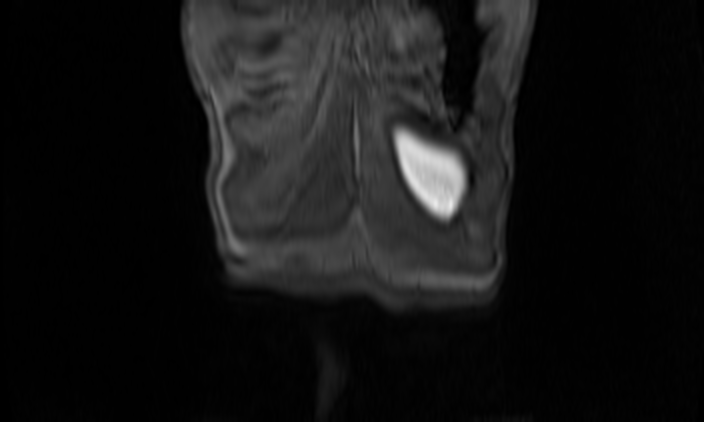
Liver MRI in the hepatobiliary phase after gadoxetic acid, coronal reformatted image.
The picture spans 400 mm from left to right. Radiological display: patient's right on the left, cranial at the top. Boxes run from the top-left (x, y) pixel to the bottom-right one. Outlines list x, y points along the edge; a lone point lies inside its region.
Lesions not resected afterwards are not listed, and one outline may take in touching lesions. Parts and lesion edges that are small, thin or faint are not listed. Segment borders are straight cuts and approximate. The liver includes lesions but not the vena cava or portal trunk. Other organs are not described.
The liver lies at outline 395,132 418,132 424,142 438,142 449,153 461,154 465,164 463,172 467,175 463,183 469,188 463,191 457,209 446,221 439,221 436,215 421,210 418,196 409,194 406,184 398,183 404,170 394,151 398,146.
This slice passes through no resected lesion.